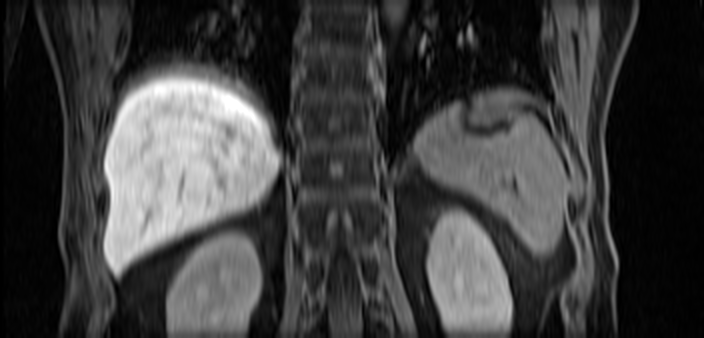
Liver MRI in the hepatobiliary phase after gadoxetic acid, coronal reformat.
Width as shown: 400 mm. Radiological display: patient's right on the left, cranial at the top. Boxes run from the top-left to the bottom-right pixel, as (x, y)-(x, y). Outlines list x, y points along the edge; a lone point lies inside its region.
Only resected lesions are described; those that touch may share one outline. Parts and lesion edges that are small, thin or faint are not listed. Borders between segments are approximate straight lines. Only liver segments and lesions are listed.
Located structures:
- Couinaud segment VI: (102, 153)-(281, 279)
- Couinaud segment VII: (104, 69)-(281, 153)
No resected lesion lies on this slice.